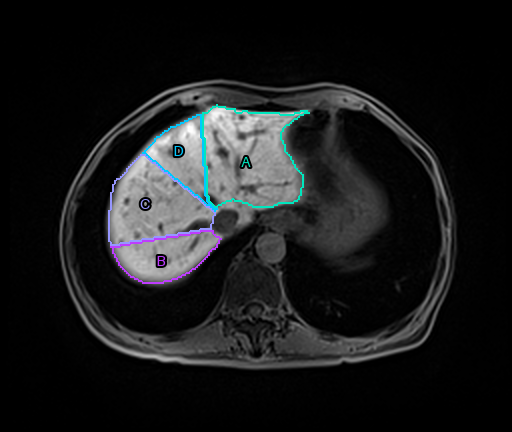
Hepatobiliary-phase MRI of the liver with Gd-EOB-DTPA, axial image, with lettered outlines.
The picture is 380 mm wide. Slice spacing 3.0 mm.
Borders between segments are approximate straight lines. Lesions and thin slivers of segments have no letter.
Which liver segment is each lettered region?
A: segment II
B: segment VII
C: segment VIII
D: segment IV